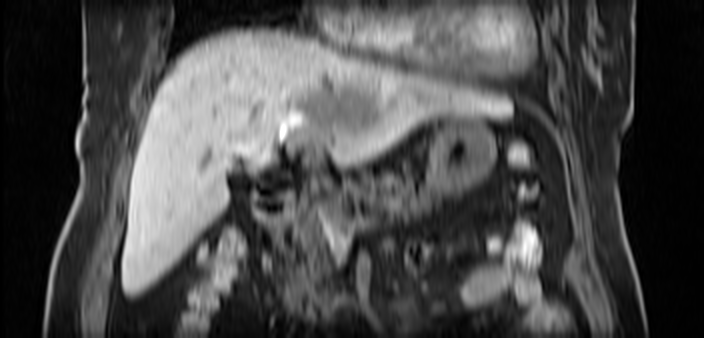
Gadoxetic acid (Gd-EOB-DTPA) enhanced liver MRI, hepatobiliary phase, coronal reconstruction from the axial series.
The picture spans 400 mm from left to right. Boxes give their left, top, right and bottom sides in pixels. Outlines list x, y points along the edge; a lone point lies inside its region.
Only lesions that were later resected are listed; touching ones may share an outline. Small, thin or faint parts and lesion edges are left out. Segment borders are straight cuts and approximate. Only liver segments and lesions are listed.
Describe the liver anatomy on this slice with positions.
S2 lies at outline (330, 53) (349, 63) (378, 63) (381, 69) (424, 74) (427, 79) (466, 79) (475, 90) (504, 95) (511, 101) (513, 114) (427, 115) (382, 153) (332, 152) (331, 142) (321, 142) (306, 131) (330, 114). S3: left=332, top=153, right=381, bottom=168. S4 lies at outline (286, 37) (329, 43) (329, 114) (305, 131) (302, 126) (281, 131) (267, 163) (266, 117) (260, 109) (264, 96) (260, 91) (263, 84) (273, 84) (284, 72). S5 lies at outline (136, 153) (265, 153) (265, 162) (262, 168) (253, 168) (244, 157) (233, 159) (233, 167) (225, 175) (229, 199) (223, 215) (193, 239) (174, 268) (129, 300) (122, 289) (122, 249) (128, 236). S8 occupies left=136, top=32, right=285, bottom=152. Hepatic lesion: left=294, top=79, right=379, bottom=131, in S2, extending into S4, 49 mm across on this slice, darker than the surrounding parenchyma.